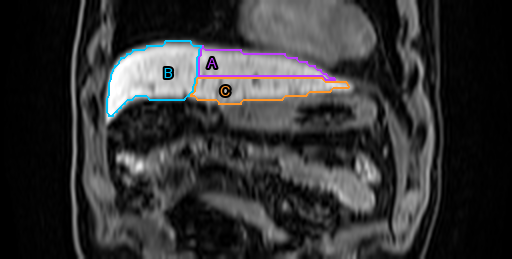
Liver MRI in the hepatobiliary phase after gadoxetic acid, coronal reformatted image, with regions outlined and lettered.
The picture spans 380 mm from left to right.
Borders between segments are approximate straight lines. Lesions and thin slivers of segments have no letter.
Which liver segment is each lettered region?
A: S2
B: S4
C: S3